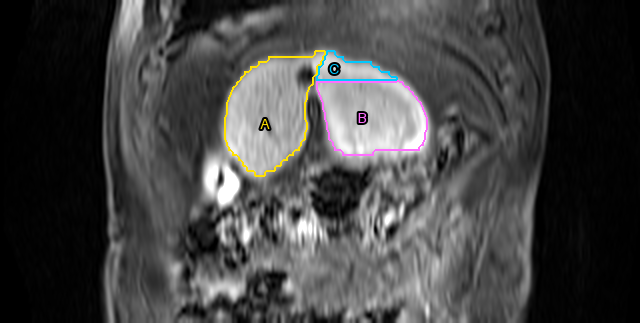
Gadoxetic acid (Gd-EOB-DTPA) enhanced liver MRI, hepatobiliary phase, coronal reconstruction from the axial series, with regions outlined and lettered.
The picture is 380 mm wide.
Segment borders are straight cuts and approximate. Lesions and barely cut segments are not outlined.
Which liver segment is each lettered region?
A: segment IV
B: segment III
C: segment II